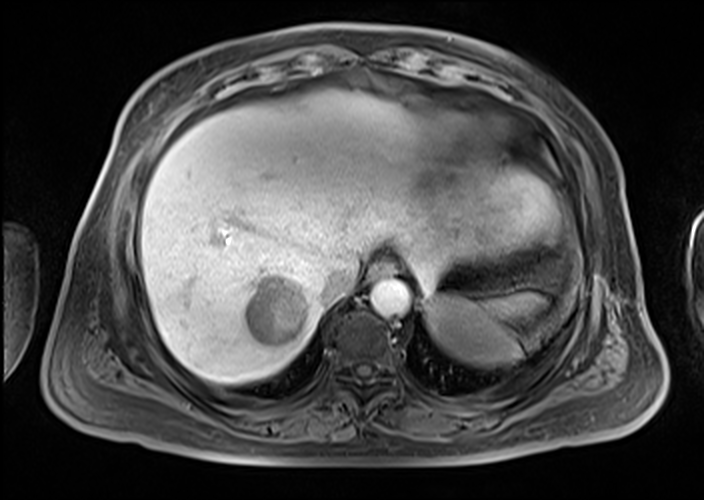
Preoperative liver MRI, hepatobiliary phase (gadoxetate), transverse slice.
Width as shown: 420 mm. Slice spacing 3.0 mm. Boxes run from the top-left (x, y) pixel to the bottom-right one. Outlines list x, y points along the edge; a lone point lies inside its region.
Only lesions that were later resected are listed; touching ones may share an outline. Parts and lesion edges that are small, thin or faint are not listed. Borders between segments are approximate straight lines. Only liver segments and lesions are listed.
Segment II lies at outline 328,90 369,96 413,118 419,128 407,160 403,189 397,200 401,219 393,231 372,235 365,249 359,253 344,253 and outline 486,172 496,176 529,172 541,178 553,190 557,225 509,255 485,263 450,265 439,274 435,291 426,295 408,263 412,226 422,212 445,202. Segment IV occupies outline 318,92 325,92 327,96 343,242 343,253 339,257 324,253 317,245 240,199 227,187 198,173 168,151 194,124 226,108 256,102 287,102. Segment VII lies at outline 312,294 319,294 323,307 315,327 301,347 273,373 229,383 212,381 184,365 168,349 154,317 154,312 164,310. Segment VIII lies at outline 166,152 317,246 324,254 335,256 321,282 319,293 152,311 146,295 148,286 140,245 142,210 152,174. Hepatic lesion: outline 264,272 279,272 286,278 299,280 305,294 307,317 303,329 295,337 279,343 250,337 242,319 246,294, lying in segment VII, partly also segment VIII, 45 mm across on this slice, hypointense relative to the liver.